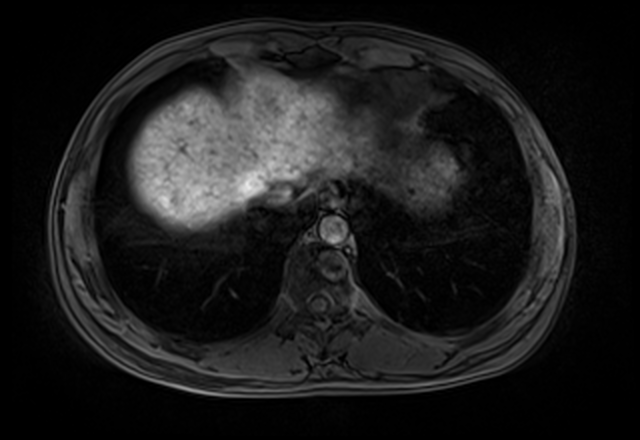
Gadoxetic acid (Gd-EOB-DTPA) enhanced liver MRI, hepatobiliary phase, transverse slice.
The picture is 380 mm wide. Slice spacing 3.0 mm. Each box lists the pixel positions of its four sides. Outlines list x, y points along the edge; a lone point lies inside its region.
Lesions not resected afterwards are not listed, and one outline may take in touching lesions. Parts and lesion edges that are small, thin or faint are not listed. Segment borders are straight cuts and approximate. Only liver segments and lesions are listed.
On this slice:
- Couinaud segment II: left=290, top=84, right=357, bottom=179
- Couinaud segment IV: outline (256, 74) (275, 74) (293, 82) (289, 100) (291, 173) (287, 181) (272, 181) (267, 185) (250, 171) (194, 95) (194, 92) (203, 90) (213, 94) (222, 104) (239, 104) (248, 97) (250, 76)
- Couinaud segment VII: outline (138, 192) (165, 192) (241, 205) (201, 227) (186, 227) (162, 219) (146, 207)
- Couinaud segment VIII: outline (188, 92) (193, 92) (215, 127) (263, 184) (261, 191) (243, 203) (165, 191) (138, 191) (134, 185) (130, 160) (146, 122) (162, 106)
No resected lesion lies on this slice.